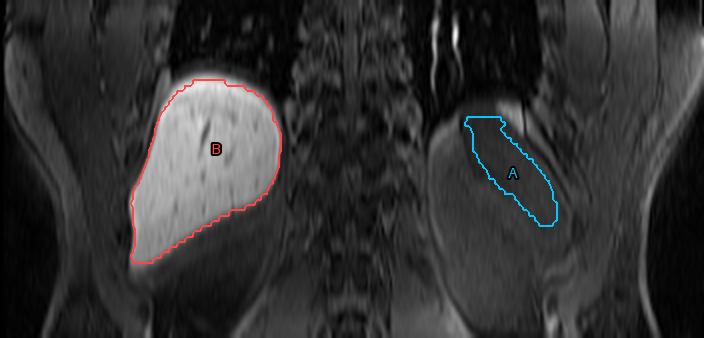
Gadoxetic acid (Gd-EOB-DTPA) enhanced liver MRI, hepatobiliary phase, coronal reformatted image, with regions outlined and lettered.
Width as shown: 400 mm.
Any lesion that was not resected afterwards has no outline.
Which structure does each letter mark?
A: spleen
B: liver